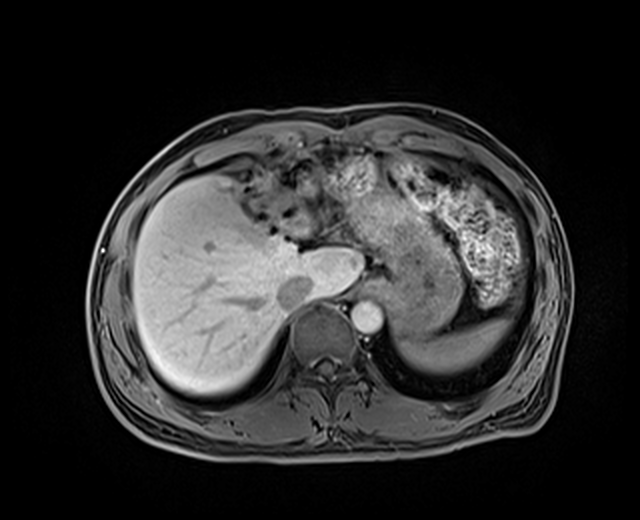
Hepatobiliary-phase MRI of the liver with Gd-EOB-DTPA, transverse slice.
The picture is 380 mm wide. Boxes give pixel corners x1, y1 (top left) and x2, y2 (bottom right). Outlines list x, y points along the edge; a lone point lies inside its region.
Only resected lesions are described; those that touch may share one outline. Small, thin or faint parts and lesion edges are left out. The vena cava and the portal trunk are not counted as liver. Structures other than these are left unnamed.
{"liver": "x1=134 y1=174 x2=363 y2=395", "spleen": "outline 498,320 507,320 509,329 481,357 449,371 424,369 410,361 398,347 400,342 423,344 455,338 458,334 465,334 468,330 481,328"}
No resected lesion lies on this slice.